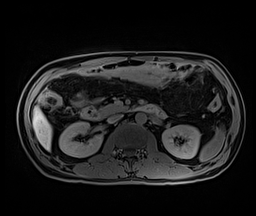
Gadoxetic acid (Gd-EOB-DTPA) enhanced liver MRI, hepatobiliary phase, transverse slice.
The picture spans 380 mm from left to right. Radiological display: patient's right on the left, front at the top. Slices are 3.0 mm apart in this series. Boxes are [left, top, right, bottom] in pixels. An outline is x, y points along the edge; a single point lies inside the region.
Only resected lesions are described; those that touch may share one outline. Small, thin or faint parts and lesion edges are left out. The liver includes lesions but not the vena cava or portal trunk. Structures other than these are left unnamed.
Liver: [33, 108, 51, 150]. Spleen: outline 219,132 221,132 223,134 223,141 219,151 212,157 204,161 201,160 200,155 202,150. Right back muscle group (paraspinal): [73, 158, 128, 178]. The left back muscle group (paraspinal) is seen at [133, 159, 191, 177].
No resected lesion lies on this slice.